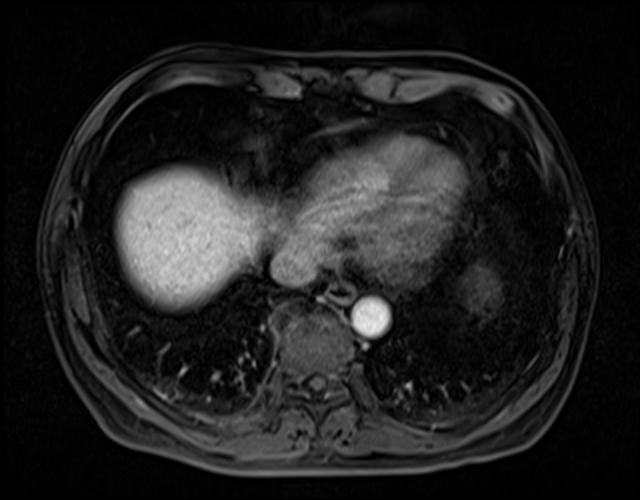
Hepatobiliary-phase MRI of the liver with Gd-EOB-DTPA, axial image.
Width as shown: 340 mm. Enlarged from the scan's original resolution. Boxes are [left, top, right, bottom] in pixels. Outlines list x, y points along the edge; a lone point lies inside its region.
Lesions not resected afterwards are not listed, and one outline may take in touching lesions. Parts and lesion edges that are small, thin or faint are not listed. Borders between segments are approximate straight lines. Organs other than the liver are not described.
Segment IV lies at outline 170,168 201,170 213,174 229,186 265,220 265,237 261,245 226,225 203,205 178,195 150,177. Segment VII is seen at outline 138,272 229,272 229,273 226,273 223,277 220,277 213,285 210,285 209,287 206,287 205,289 198,291 197,293 158,293 157,291 154,291 153,289 146,287 140,281 140,274. Segment VIII: outline 142,176 149,176 178,196 203,206 226,226 257,244 253,257 231,271 136,271 120,241 118,212 128,188.